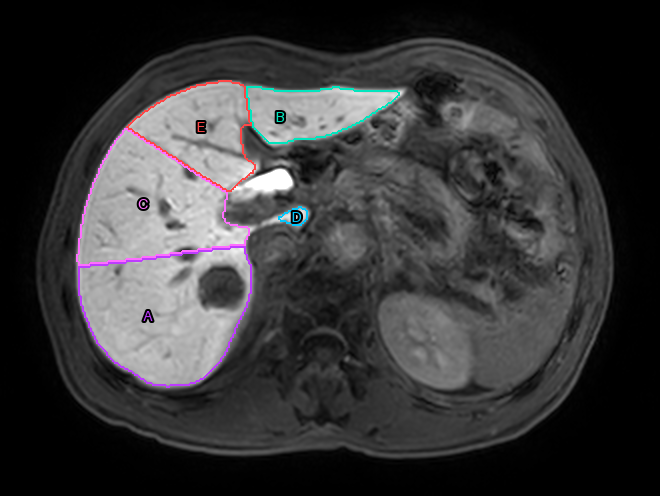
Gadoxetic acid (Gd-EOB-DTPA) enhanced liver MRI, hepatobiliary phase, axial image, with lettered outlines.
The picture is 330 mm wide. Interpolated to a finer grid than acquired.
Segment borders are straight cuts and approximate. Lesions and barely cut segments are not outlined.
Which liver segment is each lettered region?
A: segment VII
B: segment III
C: segment VIII
D: segment I
E: segment IV